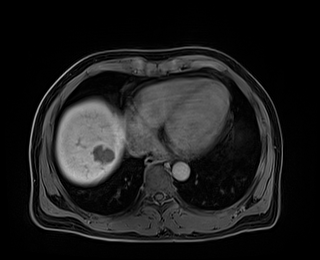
Gd-EOB-DTPA MRI, hepatobiliary phase, before liver resection: 6 axial slices through the liver, ordered from head to feet.
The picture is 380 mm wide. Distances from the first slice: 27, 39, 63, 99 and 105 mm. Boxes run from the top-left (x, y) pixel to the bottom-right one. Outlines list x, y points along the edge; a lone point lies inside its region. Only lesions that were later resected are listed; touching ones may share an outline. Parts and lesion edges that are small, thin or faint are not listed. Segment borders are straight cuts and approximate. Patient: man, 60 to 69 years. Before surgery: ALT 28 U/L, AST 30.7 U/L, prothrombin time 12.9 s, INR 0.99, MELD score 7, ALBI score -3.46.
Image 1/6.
Seen here: Couinaud segments IV, VII and VIII. Lesion at (90, 144) to (115, 166), located in Couinaud segment VIII, extending into Couinaud segment VII, measuring 31 mm on this slice, hypointense to the surrounding liver.
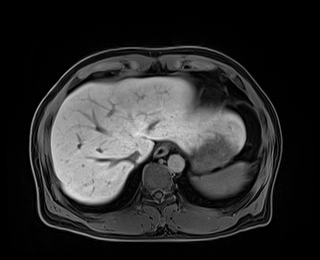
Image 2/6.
Seen here: Couinaud segments I, II, IV, VII and VIII.
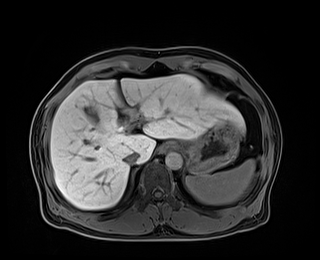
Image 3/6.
Seen here: Couinaud segments I, II, IV, VII and VIII.
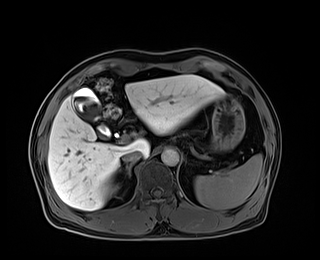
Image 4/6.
Seen here: Couinaud segments I, III, V and VI.
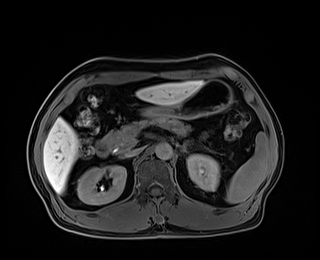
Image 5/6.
Seen here: Couinaud segments III, V and VI.
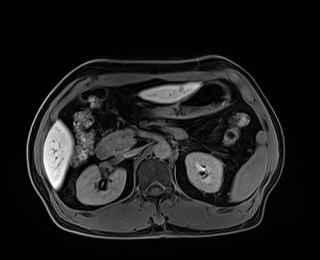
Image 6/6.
Seen here: Couinaud segments III, V and VI.
Overall: lesion in Couinaud segment VIII, up to 31 mm across; later resected. Pathology result on record: hepatocellular carcinoma. Pathology of the surrounding liver: fibrosis or cirrhosis.
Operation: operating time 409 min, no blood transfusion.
Outcome: no grade B/C post-hepatectomy liver failure.